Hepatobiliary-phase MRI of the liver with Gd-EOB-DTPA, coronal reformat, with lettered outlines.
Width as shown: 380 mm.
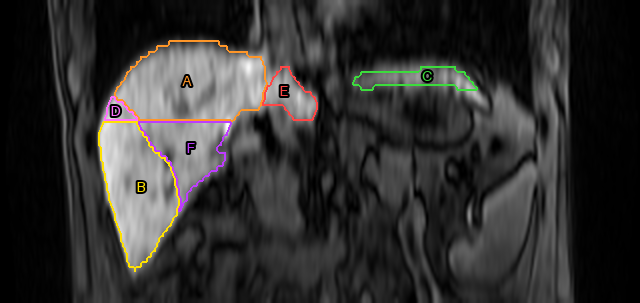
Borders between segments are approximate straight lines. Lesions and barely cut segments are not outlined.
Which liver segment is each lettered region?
A: segment VIII (right anterior section, superior)
B: segment VI (right posterior section, inferior)
C: segment II (left lateral section, superior)
D: segment VII (right posterior section, superior)
E: segment I (caudate lobe)
F: segment V (right anterior section, inferior)